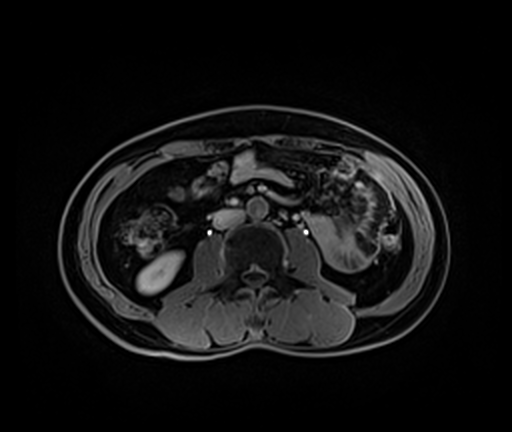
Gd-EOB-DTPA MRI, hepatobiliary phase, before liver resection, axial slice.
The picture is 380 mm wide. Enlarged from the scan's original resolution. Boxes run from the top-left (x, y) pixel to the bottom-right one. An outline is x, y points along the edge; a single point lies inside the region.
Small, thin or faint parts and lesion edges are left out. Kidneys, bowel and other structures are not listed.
The right paraspinal muscle group occupies (156, 294) to (249, 349). The left paraspinal muscle group occupies (266, 290) to (353, 345).